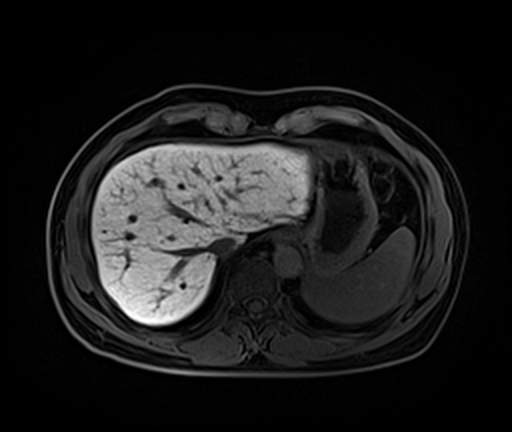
Gd-EOB-DTPA MRI, hepatobiliary phase, before liver resection, axial slice.
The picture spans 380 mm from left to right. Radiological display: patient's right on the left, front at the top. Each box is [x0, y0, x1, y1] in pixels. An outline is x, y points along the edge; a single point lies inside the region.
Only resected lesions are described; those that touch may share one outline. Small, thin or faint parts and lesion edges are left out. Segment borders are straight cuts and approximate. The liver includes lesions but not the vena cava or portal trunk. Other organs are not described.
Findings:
- Liver: outline 162,144 232,148 273,144 289,148 307,158 309,191 303,213 294,215 289,221 248,231 243,243 236,243 229,237 214,239 203,248 215,260 203,299 175,321 144,323 130,317 102,285 92,243 92,210 102,180 116,164 132,154
- Spleen: outline 398,228 407,228 413,236 411,269 401,295 387,309 363,319 338,319 320,311 306,299 304,284 308,280 335,280 351,272 371,260